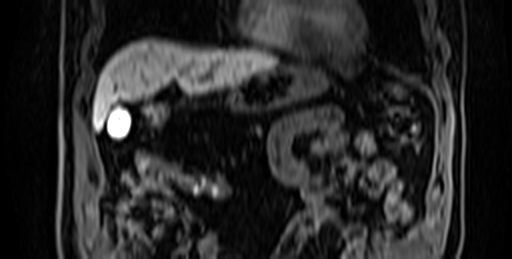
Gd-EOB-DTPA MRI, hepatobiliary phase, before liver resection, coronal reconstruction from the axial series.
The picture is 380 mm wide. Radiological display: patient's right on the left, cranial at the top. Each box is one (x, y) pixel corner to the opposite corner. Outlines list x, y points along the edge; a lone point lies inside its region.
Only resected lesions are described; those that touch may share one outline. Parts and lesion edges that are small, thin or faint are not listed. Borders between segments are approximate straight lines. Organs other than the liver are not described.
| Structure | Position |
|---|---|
| segment II (left lateral section, superior) | outline 198,49 263,49 265,53 271,53 275,57 275,63 266,72 253,72 244,80 182,80 184,74 192,67 |
| segment III (left lateral section, inferior) | outline 178,81 239,81 239,83 231,84 228,88 215,88 212,92 199,92 196,96 191,96 180,87 |
| segment IV (left medial section) | outline 135,40 170,40 173,45 197,49 197,55 181,80 171,80 152,96 141,96 138,100 119,100 107,110 100,124 94,112 94,98 102,69 114,53 118,53 126,45 132,45 |
This slice passes through no resected lesion.